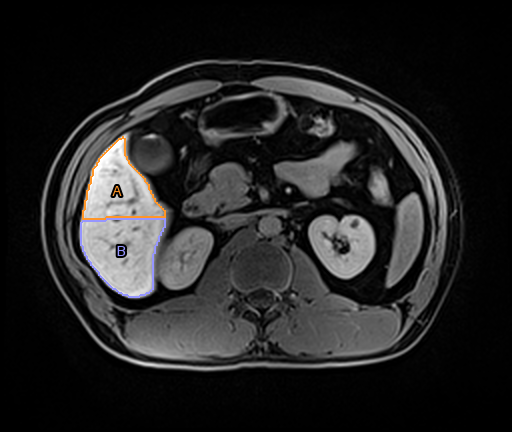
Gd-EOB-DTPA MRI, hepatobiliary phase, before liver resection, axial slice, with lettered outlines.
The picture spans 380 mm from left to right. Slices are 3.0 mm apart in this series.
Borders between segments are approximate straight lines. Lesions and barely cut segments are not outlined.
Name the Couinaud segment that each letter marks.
A: segment 5
B: segment 6